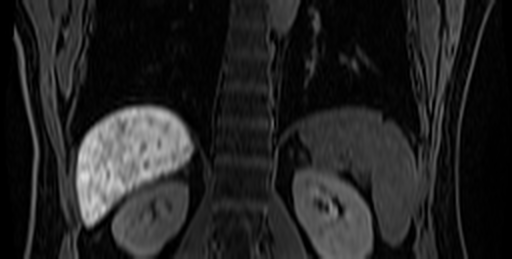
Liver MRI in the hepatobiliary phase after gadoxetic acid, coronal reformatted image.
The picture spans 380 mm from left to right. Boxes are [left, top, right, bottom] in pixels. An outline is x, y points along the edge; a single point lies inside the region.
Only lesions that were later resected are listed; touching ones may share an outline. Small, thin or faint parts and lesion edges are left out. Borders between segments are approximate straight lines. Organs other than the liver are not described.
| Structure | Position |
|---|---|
| segment VI | outline 80,150 191,152 187,160 170,173 163,173 160,177 145,181 142,185 135,185 133,189 123,193 96,222 87,226 82,217 76,184 |
| segment VII | [80, 105, 191, 149] |